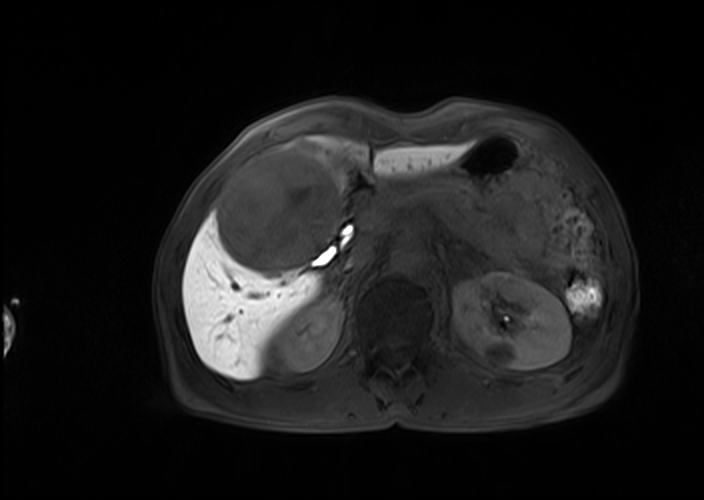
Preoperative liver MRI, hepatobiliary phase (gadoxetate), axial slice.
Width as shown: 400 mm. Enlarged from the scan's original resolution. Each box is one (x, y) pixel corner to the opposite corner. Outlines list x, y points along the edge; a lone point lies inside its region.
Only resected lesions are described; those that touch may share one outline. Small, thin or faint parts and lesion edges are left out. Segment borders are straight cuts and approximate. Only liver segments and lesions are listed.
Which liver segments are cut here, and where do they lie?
Couinaud segment III lies at (415, 159). Couinaud segment IV is seen at (320, 169). Couinaud segment V: (256, 241). Couinaud segment VI is seen at (231, 340). The liver lesion occupies (216, 140) to (355, 277), in Couinaud segment V, partly also Couinaud segment IV, longest diameter 91 mm here, hypointense relative to the liver.